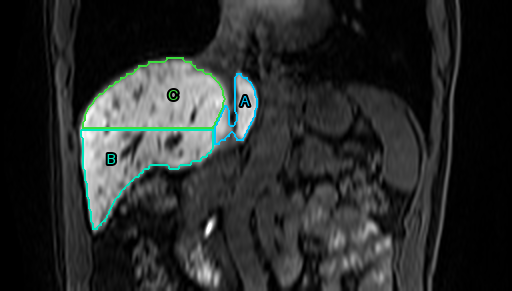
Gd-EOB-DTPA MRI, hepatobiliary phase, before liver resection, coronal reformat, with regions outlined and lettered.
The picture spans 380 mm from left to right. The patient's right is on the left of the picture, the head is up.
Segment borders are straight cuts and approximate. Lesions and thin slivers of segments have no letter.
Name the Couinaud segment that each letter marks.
A: segment I (caudate lobe)
B: segment V (right anterior section, inferior)
C: segment VIII (right anterior section, superior)